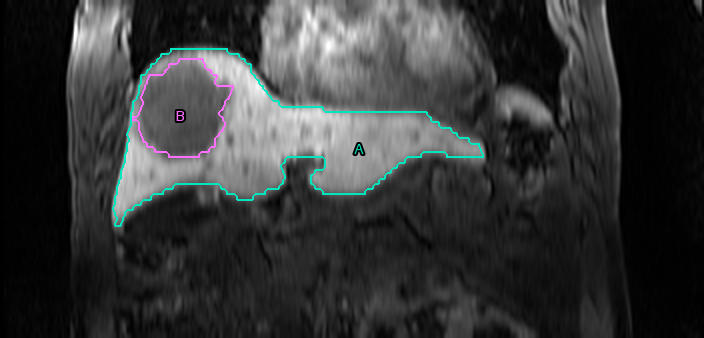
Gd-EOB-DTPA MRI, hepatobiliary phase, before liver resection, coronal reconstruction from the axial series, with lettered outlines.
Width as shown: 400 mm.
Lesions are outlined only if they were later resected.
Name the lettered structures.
A: liver
B: focal liver lesion (later resected)